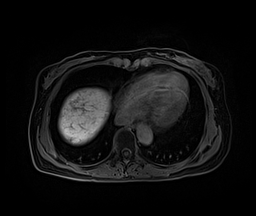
Liver MRI in the hepatobiliary phase after gadoxetic acid: 7 axial slices through the liver, ordered from head to feet.
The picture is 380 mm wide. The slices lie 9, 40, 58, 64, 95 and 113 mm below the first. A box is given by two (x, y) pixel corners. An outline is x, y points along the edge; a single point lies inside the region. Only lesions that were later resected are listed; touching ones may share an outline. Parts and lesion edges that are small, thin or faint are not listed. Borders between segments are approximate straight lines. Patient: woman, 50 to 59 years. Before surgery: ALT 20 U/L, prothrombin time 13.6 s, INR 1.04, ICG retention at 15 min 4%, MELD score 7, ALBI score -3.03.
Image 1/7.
Cuts Couinaud segments IV, VII and VIII.
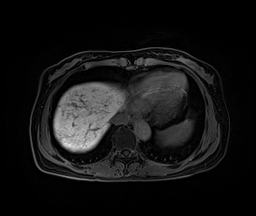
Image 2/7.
Cuts Couinaud segments II, IV, VII and VIII.
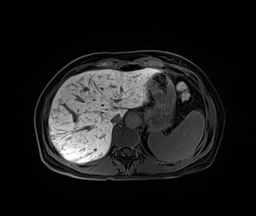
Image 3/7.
Cuts Couinaud segments I, II, IV, VII and VIII.
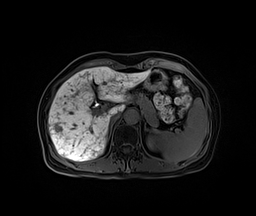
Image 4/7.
Cuts Couinaud segments I, III, IV, V and VI. Lesion at (54, 123)-(62, 132), lying in Couinaud segment V, longest diameter 16 mm here, hypointense to the surrounding liver.
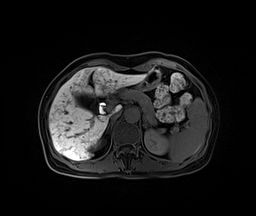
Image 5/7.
Cuts Couinaud segments III, IV, V and VI.
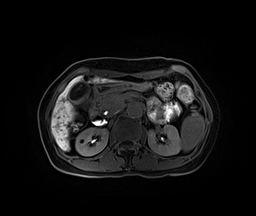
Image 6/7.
Cuts the liver.
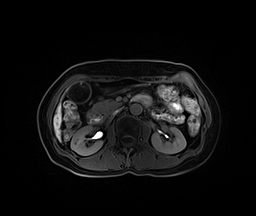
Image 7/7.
Cuts the liver.
Overall: lesion in Couinaud segment V, up to 16 mm across; later resected. Histology of the resected specimen: acute liver injury. Pathology of the surrounding liver: hepatitis.
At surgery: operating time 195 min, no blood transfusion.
No post-hepatectomy liver failure of grade B or C was recorded.